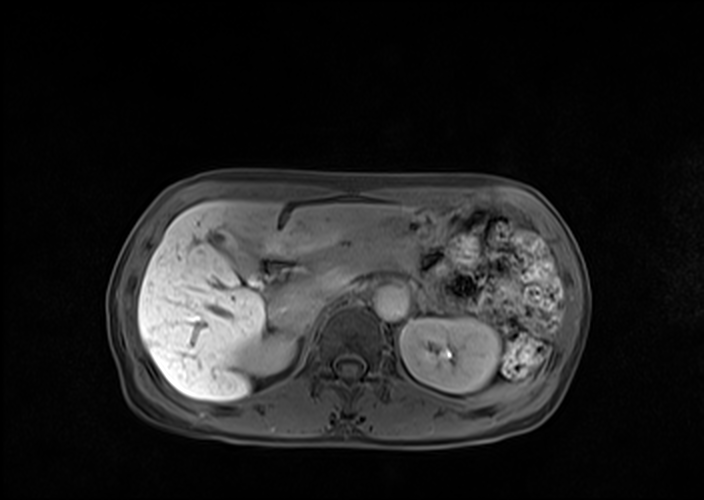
Hepatobiliary-phase MRI of the liver with Gd-EOB-DTPA, axial slice.
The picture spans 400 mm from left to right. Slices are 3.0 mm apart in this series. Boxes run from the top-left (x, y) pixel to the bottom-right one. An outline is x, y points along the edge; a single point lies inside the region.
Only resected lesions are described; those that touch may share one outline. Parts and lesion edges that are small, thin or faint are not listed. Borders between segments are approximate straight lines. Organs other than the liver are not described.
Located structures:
- Segment III: outline 328,204 383,204 399,206 399,209 383,223 348,233 331,245 282,255 278,251 278,236 292,212 296,208
- Segment IV: outline 204,202 277,204 281,208 277,214 277,227 281,230 277,236 277,251 252,243 231,227 212,235 192,213 196,204
- Segment V: outline 184,210 191,210 209,230 207,239 231,262 243,285 263,300 263,325 251,339 240,339 160,369 140,333 138,296 154,252 166,237 168,226
- Segment VI: outline 240,340 243,341 231,352 229,371 249,382 247,397 233,401 194,399 178,391 162,373 166,368
This slice passes through no resected lesion.